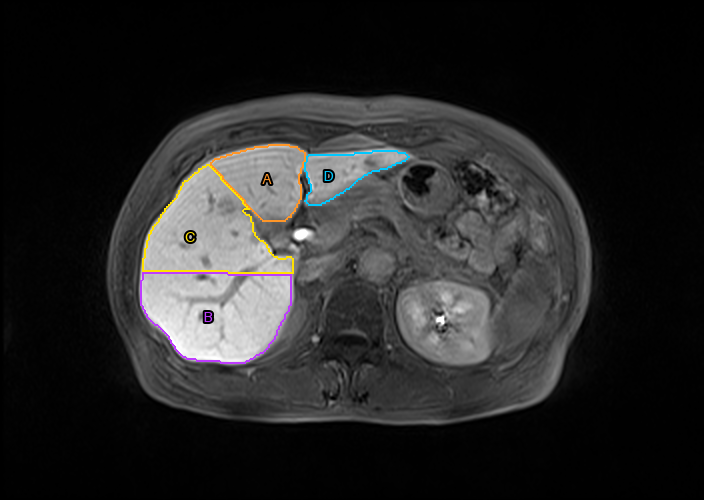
Gd-EOB-DTPA MRI, hepatobiliary phase, before liver resection, axial image, with lettered outlines.
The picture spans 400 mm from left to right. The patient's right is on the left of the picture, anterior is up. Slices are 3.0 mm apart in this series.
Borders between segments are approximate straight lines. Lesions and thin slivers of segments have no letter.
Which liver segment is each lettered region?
A: segment IV
B: segment VI
C: segment V
D: segment III